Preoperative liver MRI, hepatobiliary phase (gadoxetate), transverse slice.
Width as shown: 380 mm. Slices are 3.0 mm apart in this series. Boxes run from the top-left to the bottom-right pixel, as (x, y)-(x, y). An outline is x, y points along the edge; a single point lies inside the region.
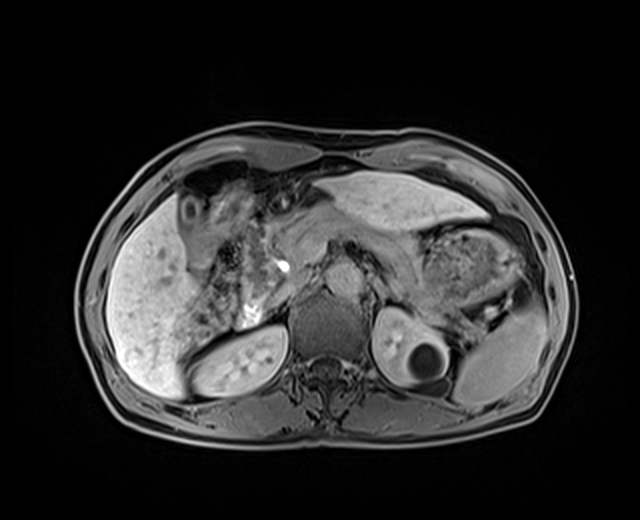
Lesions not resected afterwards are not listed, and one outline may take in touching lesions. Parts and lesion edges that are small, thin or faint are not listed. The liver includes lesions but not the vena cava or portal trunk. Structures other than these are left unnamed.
{"liver": "(106, 192)-(201, 399) and (310, 172)-(491, 233)", "spleen": "(456, 316)-(541, 403)", "right paraspinal musculature": "(198, 390)-(321, 433)", "left paraspinal musculature": "(328, 390)-(453, 435)"}
No lesion that was later resected is cut by this slice.